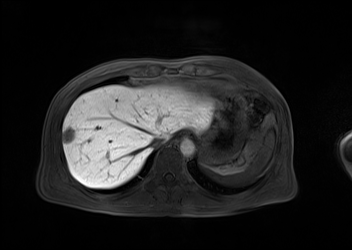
Gd-EOB-DTPA MRI, hepatobiliary phase, before liver resection, axial slice.
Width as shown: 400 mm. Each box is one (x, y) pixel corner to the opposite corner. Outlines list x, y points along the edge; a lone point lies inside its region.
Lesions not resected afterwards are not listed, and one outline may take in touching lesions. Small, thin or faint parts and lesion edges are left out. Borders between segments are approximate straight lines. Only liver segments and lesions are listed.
{"Couinaud segment I": "outline 159,132 166,132 167,133 168,133 169,134 169,138 168,139 168,140 164,140 163,138 159,138 158,137 157,137 155,135 155,134 156,134", "Couinaud segment II": "outline 156,87 182,90 203,103 212,104 213,114 209,125 204,130 197,130 191,126 185,126 170,133 166,131 158,132", "Couinaud segment IV": "outline 109,85 118,85 127,88 154,87 157,119 157,132 154,135 76,99 89,91", "Couinaud segment VII": "outline 146,147 152,147 152,150 144,159 137,174 117,187 90,188 83,185 71,174 120,156 144,149", "Couinaud segment VIII": "outline 75,100 130,126 151,134 153,139 145,147 71,173 68,170 62,144 62,127 69,108", "lesion": "outline 67,126 71,127 74,130 74,138 69,143 64,143 62,142 62,132 64,131; in Couinaud segment VIII; measuring 21 mm on this slice; hypointense relative to the liver"}